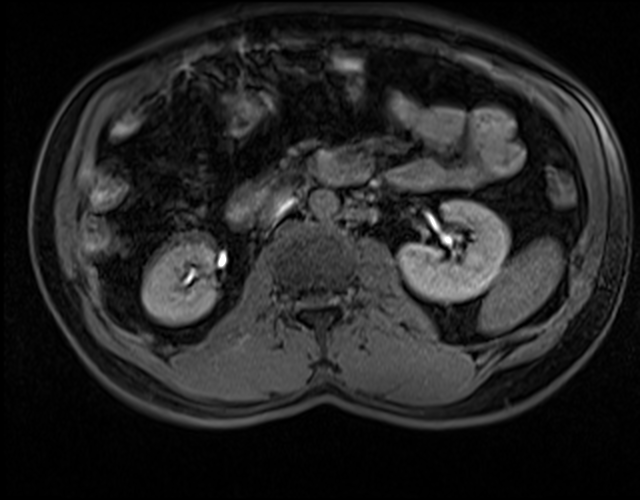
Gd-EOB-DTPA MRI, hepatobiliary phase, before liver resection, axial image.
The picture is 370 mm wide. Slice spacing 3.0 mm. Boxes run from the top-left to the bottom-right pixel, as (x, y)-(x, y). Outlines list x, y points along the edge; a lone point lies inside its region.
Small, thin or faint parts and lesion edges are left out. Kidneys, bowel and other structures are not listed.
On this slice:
- Spleen: (480, 242)-(559, 329)
- Right back muscle group (paraspinal): (170, 322)-(319, 401)
- Left back muscle group (paraspinal): (328, 310)-(473, 401)